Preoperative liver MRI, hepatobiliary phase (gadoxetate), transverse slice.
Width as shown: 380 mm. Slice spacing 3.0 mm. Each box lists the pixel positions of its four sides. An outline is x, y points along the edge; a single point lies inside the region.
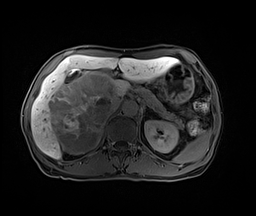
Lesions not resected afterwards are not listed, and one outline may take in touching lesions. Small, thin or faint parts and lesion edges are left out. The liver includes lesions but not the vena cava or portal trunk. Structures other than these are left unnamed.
The liver occupies outline (73, 54) (119, 58) (175, 57) (180, 63) (146, 81) (135, 81) (124, 76) (117, 63) (115, 68) (101, 68) (99, 71) (109, 74) (113, 81) (125, 80) (130, 85) (124, 94) (116, 96) (103, 135) (92, 148) (75, 154) (67, 153) (63, 148) (60, 157) (54, 158) (43, 153) (35, 143) (32, 110) (41, 84) (60, 62). Spleen: outline (207, 131) (209, 132) (209, 142) (208, 143) (208, 148) (203, 156) (192, 161) (174, 161) (173, 160) (175, 157) (176, 157) (182, 151) (183, 151) (191, 143) (193, 142) (193, 141) (204, 135). The right paraspinal muscle group lies at left=65, top=155, right=118, bottom=173. Left paraspinal muscle group: left=125, top=153, right=177, bottom=174. The focal liver lesion is seen at left=49, top=72, right=116, bottom=154, longest diameter 132 mm here, hypointense to the surrounding liver.